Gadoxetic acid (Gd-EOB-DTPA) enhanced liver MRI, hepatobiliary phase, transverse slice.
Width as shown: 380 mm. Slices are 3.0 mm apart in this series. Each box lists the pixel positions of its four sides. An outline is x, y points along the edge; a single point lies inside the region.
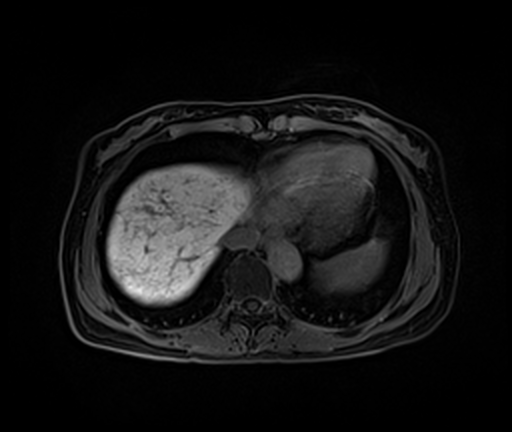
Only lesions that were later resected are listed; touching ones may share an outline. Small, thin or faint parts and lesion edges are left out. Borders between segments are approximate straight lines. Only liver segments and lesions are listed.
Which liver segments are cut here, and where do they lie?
Couinaud segment II is seen at (236, 194). Couinaud segment IV: (195, 189). Couinaud segment VII: (166, 278). Couinaud segment VIII is seen at (143, 228).
No resected lesion lies on this slice.